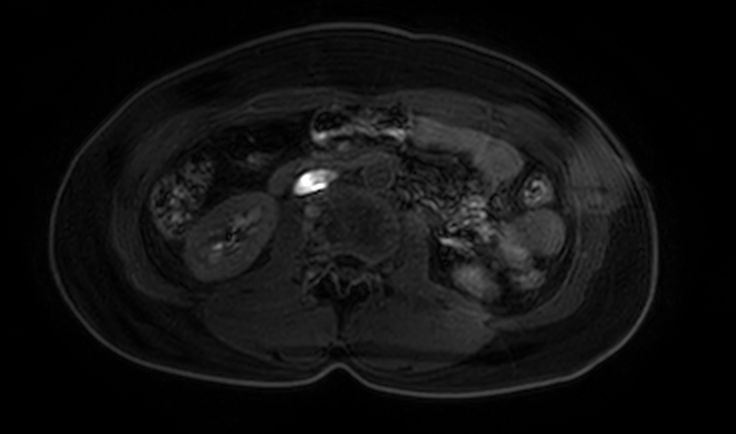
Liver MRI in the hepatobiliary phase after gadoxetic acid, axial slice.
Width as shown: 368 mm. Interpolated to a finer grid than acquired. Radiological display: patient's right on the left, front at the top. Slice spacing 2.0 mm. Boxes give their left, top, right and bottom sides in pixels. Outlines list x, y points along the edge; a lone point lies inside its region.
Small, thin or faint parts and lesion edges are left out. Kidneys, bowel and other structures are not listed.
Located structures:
- Right paraspinal muscle group (erector spinae): left=204, top=282, right=335, bottom=363
- Left paraspinal muscle group (erector spinae): left=354, top=296, right=491, bottom=369